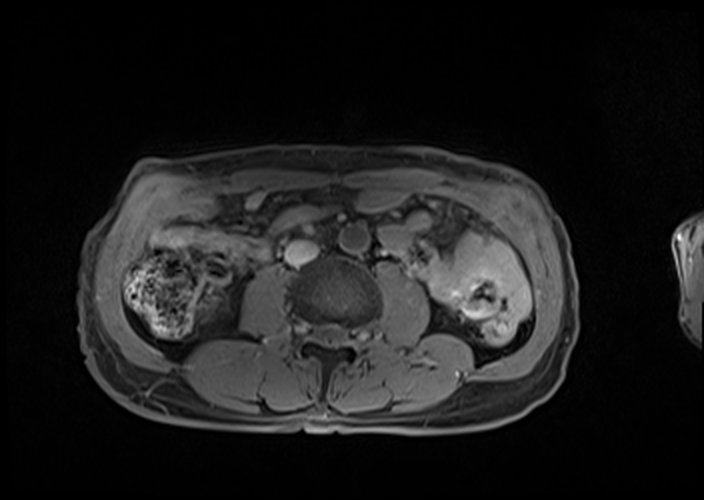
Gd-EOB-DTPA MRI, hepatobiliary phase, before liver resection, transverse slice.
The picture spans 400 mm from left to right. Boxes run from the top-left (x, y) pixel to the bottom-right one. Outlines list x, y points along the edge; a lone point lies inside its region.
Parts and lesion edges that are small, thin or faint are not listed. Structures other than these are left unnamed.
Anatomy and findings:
- Right paraspinal muscle group (erector spinae): (192, 354) to (315, 413)
- Left paraspinal muscle group (erector spinae): (328, 360) to (449, 411)